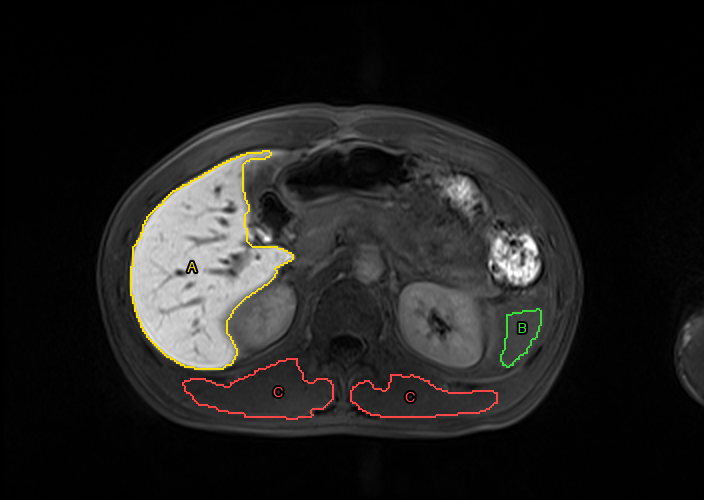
Preoperative liver MRI, hepatobiliary phase (gadoxetate), axial slice, with regions outlined and lettered.
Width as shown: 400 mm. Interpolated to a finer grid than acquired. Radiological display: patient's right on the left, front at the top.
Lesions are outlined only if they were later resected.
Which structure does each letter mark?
A: liver
B: spleen
C: paraspinal muscle group